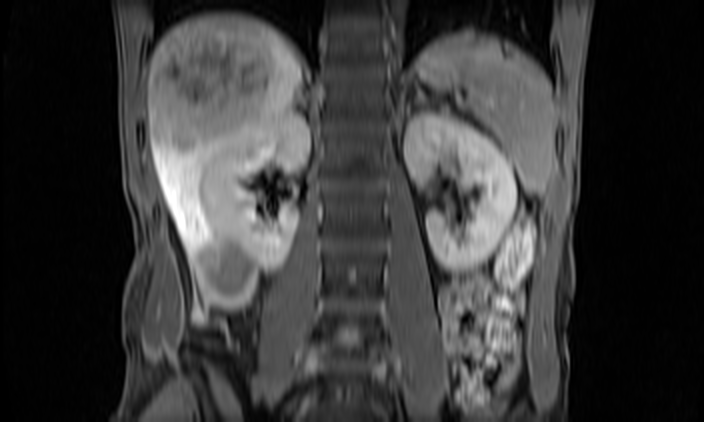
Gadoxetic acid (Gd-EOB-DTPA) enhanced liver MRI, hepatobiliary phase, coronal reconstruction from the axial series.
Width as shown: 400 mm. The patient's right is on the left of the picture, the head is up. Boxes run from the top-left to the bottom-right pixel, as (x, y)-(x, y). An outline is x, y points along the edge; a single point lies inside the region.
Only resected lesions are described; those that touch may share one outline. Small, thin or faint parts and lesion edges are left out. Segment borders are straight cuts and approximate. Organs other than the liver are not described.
Segment 6 lies at outline (149, 126) (249, 127) (221, 143) (199, 180) (209, 225) (221, 237) (234, 237) (245, 257) (259, 265) (246, 310) (200, 304) (204, 296) (198, 275) (186, 257) (178, 222) (162, 199). Segment 7 occupies outline (205, 16) (240, 16) (243, 21) (270, 26) (291, 48) (293, 61) (301, 69) (299, 88) (293, 91) (293, 104) (287, 106) (283, 119) (276, 126) (150, 125) (148, 69) (156, 48) (163, 37) (176, 32) (179, 26) (190, 26). Liver lesion: outline (209, 26) (236, 26) (239, 32) (254, 37) (263, 48) (263, 56) (269, 59) (263, 104) (233, 141) (217, 141) (214, 147) (157, 147) (154, 133) (158, 119) (156, 75) (160, 59) (166, 58) (195, 32) (206, 32) and outline (227, 237) (234, 237) (239, 244) (229, 249) (231, 253) (244, 253) (246, 258) (255, 259) (255, 278) (240, 300) (225, 300) (214, 284) (203, 284) (204, 275) (210, 270) (196, 262) (199, 253) (224, 243), in segment 7 with extension into segment 6, 83 mm across on this slice (largest piece), hypointense to the surrounding liver.